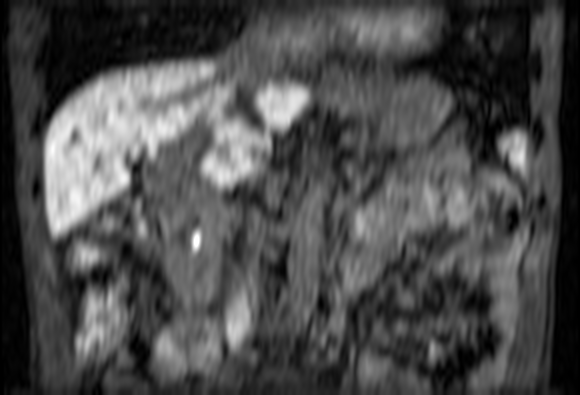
Preoperative liver MRI, hepatobiliary phase (gadoxetate), coronal reconstruction from the axial series.
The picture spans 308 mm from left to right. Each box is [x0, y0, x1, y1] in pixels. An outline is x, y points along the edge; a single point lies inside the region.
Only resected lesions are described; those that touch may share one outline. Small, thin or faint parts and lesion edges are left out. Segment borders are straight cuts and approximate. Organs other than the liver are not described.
Findings:
- S1: outline 231,98 247,99 251,116 271,139 269,162 257,164 250,177 239,177 236,183 213,183 210,177 202,176 200,169 204,153 212,143 208,126
- S2: outline 259,86 302,86 307,93 305,103 290,118 286,131 271,131 267,137 254,117 248,99
- S4: outline 208,72 210,85 230,86 231,97 223,110 217,111 210,118 208,125 199,124 196,131 183,131 180,137 172,137 176,126 182,123 183,118 190,116 194,93 201,86 207,85
- S5: outline 44,165 127,165 129,182 112,196 105,196 94,210 87,210 76,223 55,236 48,222
- S8: outline 161,59 196,59 207,67 206,85 193,93 189,116 171,137 148,150 131,150 127,164 44,164 48,126 67,99 103,72 158,66
- Focal liver lesion: outline 253,138 266,138 267,139 267,143 269,146 269,162 268,164 251,164 250,159 248,157 244,156 244,153 248,149 248,146 252,143; located in S1; longest diameter 16 mm here